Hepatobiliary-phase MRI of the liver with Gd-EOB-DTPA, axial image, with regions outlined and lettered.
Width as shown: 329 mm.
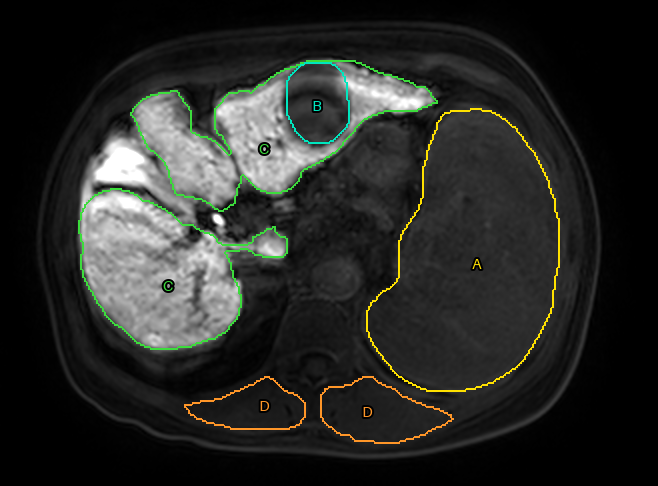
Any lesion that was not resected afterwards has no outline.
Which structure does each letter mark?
A: spleen
B: hepatic lesion (later resected)
C: liver
D: paraspinal muscle group